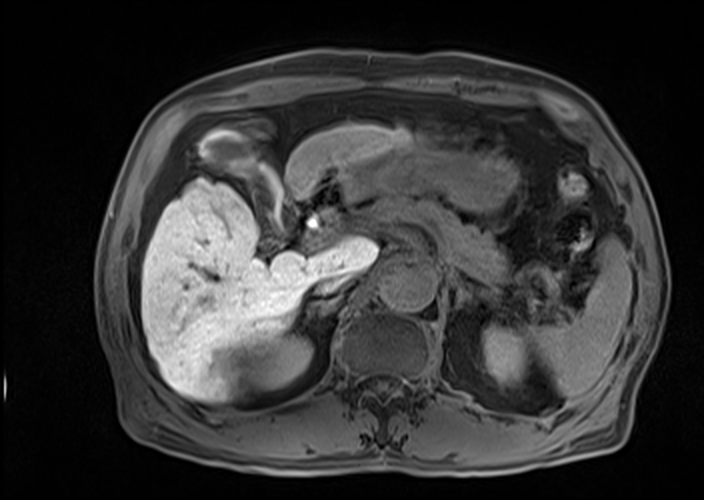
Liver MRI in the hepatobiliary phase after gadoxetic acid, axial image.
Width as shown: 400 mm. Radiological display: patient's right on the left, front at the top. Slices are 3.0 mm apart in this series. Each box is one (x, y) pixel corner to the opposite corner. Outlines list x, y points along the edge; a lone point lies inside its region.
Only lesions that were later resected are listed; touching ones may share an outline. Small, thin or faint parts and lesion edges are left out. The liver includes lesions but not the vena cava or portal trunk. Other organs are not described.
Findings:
- Liver: outline 196,180 227,186 249,208 257,228 253,255 268,266 284,252 313,258 339,246 346,236 371,238 379,246 379,253 365,269 312,281 275,333 234,349 227,356 229,393 225,399 213,401 182,393 164,379 142,321 148,246 166,206 181,198 and outline 344,126 405,130 409,141 363,161 328,165 311,193 305,199 296,199 284,181 286,164 310,138
- Spleen: outline 610,244 623,248 629,264 629,293 615,326 613,345 587,385 575,393 564,393 542,363 538,338 542,330 571,324 582,313 584,300 596,287 604,267 602,252
- Right paraspinal muscle group: outline 330,398 347,406 346,422 352,421 354,410 369,410 375,418 371,437 357,434 359,451 258,453 224,437 226,426 253,424 258,418 285,418
- Left paraspinal muscle group: outline 424,400 435,400 456,414 500,426 527,424 543,441 525,455 493,461 456,461 453,451 441,459 402,455 404,438 394,443 388,437 386,420 405,416 415,426
No resected lesion lies on this slice.